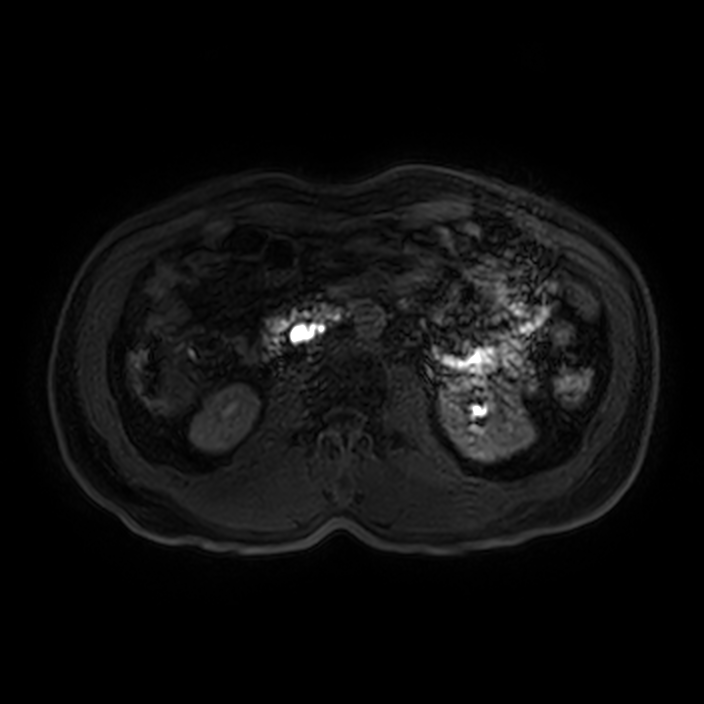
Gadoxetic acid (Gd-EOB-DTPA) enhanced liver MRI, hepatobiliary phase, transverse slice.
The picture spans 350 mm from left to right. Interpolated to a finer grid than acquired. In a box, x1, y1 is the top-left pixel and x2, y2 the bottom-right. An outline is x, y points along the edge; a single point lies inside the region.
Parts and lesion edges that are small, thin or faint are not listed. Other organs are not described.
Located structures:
- Right paraspinal musculature: x1=194 y1=448 x2=341 y2=529
- Left paraspinal musculature: x1=360 y1=448 x2=509 y2=533